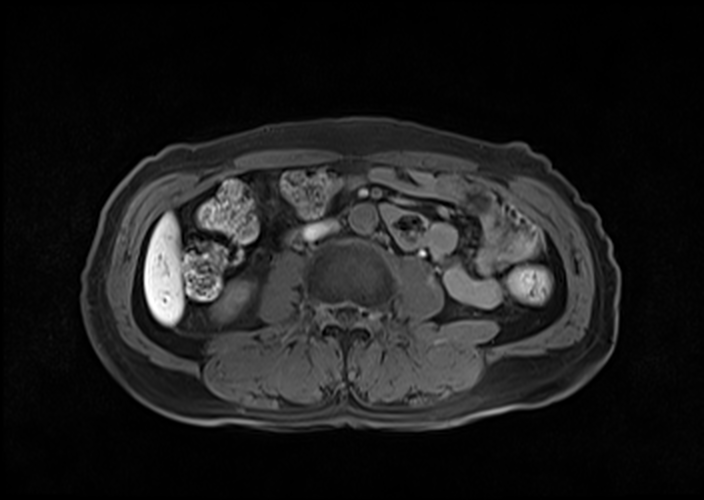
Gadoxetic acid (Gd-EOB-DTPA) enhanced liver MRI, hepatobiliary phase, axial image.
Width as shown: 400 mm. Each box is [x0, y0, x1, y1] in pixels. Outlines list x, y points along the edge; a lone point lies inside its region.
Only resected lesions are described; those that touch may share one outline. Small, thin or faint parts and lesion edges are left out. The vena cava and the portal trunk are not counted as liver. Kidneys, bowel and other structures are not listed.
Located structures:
- Liver: [144, 212, 183, 325]
- Right back muscle group (paraspinal): [208, 340, 339, 405]
- Left back muscle group (paraspinal): [348, 344, 479, 401]